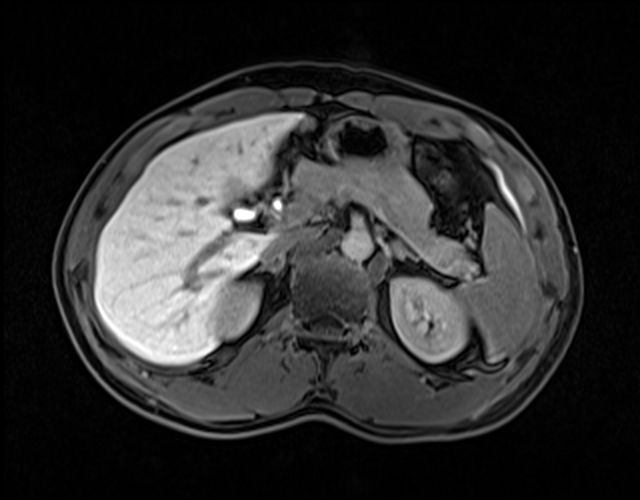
Gd-EOB-DTPA MRI, hepatobiliary phase, before liver resection, axial image.
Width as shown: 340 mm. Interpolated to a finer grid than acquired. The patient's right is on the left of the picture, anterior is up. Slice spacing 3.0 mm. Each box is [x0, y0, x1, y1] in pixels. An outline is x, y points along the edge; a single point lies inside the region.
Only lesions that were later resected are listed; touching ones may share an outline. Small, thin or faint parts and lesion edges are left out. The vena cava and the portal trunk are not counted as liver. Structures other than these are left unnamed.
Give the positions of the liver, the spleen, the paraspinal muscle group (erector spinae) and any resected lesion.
The liver lies at [96, 114, 301, 363]. The spleen occupies [460, 208, 537, 359]. The right paraspinal muscle group (erector spinae) is seen at [156, 344, 313, 417]. The left paraspinal muscle group (erector spinae) is seen at [330, 354, 503, 423]. The hepatic lesion occupies [300, 118, 315, 133], measuring 9 mm on this slice, hypointense relative to the liver.